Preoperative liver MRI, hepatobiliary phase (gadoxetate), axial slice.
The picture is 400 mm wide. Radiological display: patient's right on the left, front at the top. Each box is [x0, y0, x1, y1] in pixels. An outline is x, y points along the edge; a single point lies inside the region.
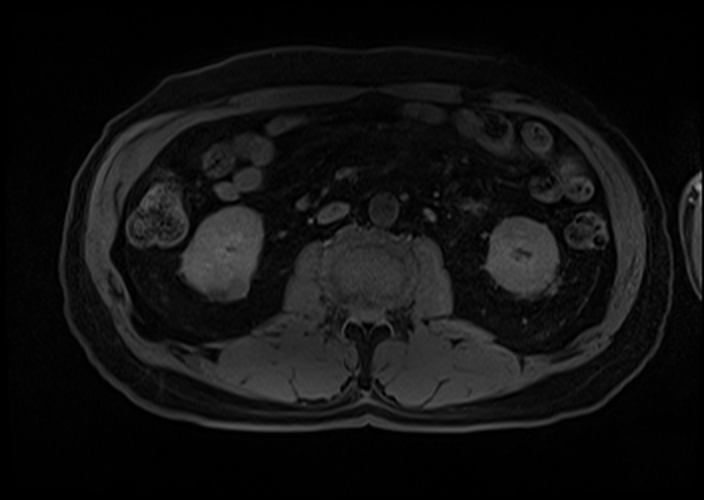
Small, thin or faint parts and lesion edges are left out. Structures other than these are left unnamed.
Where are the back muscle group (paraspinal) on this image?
Right back muscle group (paraspinal): [218, 336, 357, 399]. The left back muscle group (paraspinal) occupies [374, 334, 519, 403].